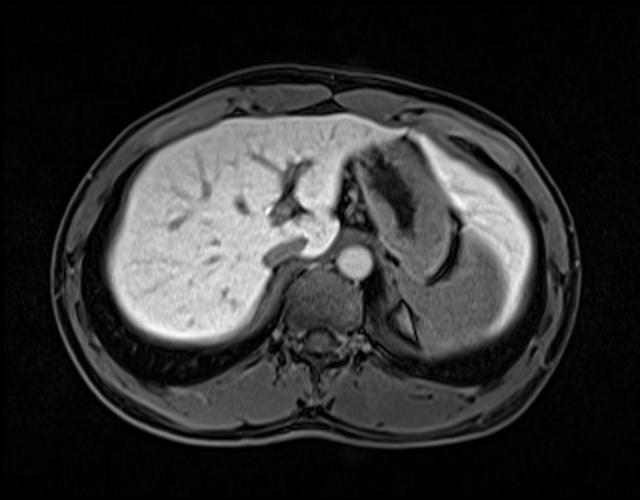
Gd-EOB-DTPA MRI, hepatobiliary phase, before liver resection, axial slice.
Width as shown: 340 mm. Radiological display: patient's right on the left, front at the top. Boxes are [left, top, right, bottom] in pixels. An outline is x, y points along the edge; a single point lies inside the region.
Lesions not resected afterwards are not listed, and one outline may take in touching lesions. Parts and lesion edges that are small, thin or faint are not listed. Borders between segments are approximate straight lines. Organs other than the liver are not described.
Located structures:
- S1: (317, 229)
- S3: (323, 142) and (490, 213)
- S4: (255, 151)
- S7: (204, 300)
- S8: (184, 207)